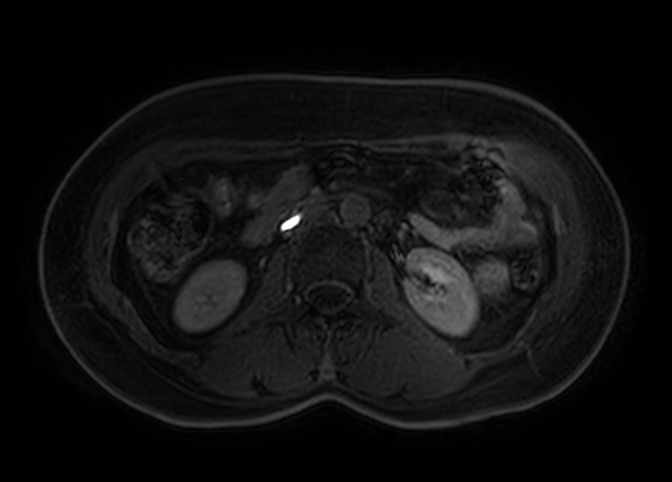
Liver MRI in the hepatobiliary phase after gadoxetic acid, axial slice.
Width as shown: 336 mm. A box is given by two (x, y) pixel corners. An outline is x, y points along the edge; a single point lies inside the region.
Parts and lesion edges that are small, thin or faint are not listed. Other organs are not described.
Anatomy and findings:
- Right paraspinal muscle group (erector spinae): (202, 328)-(319, 395)
- Left paraspinal muscle group (erector spinae): (336, 326)-(467, 397)